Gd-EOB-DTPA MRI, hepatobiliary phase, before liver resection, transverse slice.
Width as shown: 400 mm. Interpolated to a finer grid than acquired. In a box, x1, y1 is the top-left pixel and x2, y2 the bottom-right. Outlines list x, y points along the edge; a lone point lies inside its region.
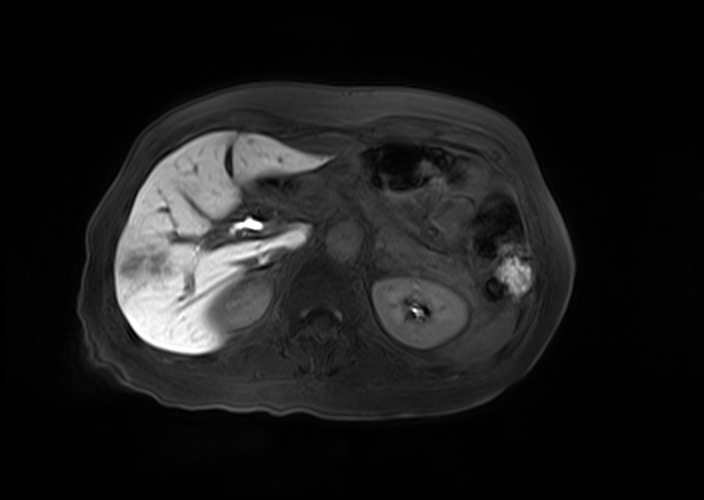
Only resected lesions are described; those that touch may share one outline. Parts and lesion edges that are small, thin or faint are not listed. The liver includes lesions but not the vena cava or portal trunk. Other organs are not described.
Located structures:
- Liver: outline 220,130 235,132 234,144 242,134 261,134 331,159 309,171 262,173 241,186 237,203 199,238 200,252 277,238 298,224 307,224 309,235 297,247 278,245 237,262 237,281 207,314 221,330 215,351 168,351 142,339 122,313 116,248 152,170 186,142
- Spleen: outline 502,316 511,318 509,337 503,343 498,343 493,351 486,353 483,357 470,359 466,355 466,346 480,332 483,332 490,324 493,324
- Right paraspinal musculature: (266, 361)
- Left paraspinal musculature: (372, 367)
- Lesion: x1=120 y1=254 x2=145 y2=275 and x1=150 y1=252 x2=173 y2=275; measuring 16 mm on this slice (largest piece); hypointense relative to the liver